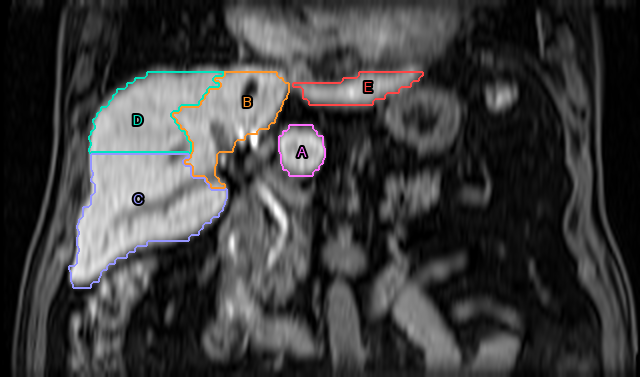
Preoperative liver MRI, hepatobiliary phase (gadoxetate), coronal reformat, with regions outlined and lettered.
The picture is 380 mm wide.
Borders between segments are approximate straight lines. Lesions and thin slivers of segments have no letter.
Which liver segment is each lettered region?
A: segment I (caudate lobe)
B: segment IV (left medial section)
C: segment V (right anterior section, inferior)
D: segment VIII (right anterior section, superior)
E: segment II (left lateral section, superior)